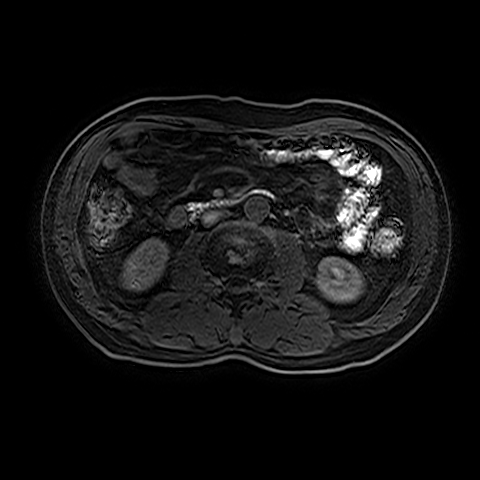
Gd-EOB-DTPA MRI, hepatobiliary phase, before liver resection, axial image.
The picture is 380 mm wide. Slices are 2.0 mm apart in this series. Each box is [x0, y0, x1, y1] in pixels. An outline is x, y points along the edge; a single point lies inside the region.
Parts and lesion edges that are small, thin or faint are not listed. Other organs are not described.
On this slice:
- Right back muscle group (paraspinal): [141, 291, 231, 346]
- Left back muscle group (paraspinal): [240, 308, 333, 355]